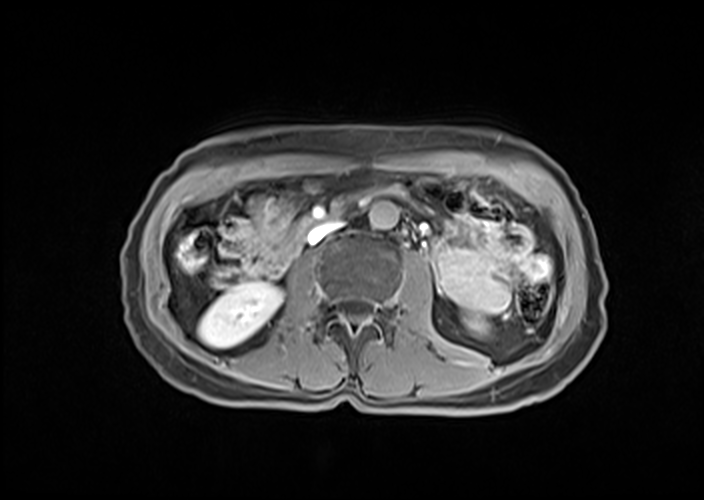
Preoperative liver MRI, hepatobiliary phase (gadoxetate), axial slice.
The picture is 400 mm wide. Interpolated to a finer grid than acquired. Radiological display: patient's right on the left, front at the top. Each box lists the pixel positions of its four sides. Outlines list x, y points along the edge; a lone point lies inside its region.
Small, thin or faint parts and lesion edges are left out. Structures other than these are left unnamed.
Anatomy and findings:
- Right paraspinal muscle group: outline (296, 334) (309, 334) (314, 348) (323, 348) (326, 342) (335, 344) (345, 370) (339, 385) (308, 389) (294, 379) (289, 387) (282, 387) (254, 381) (234, 369) (240, 356) (277, 350)
- Left paraspinal muscle group: outline (398, 338) (415, 342) (438, 360) (473, 360) (485, 364) (489, 371) (479, 383) (451, 393) (424, 393) (421, 387) (407, 397) (366, 393) (362, 381) (364, 350) (383, 344) (391, 352)